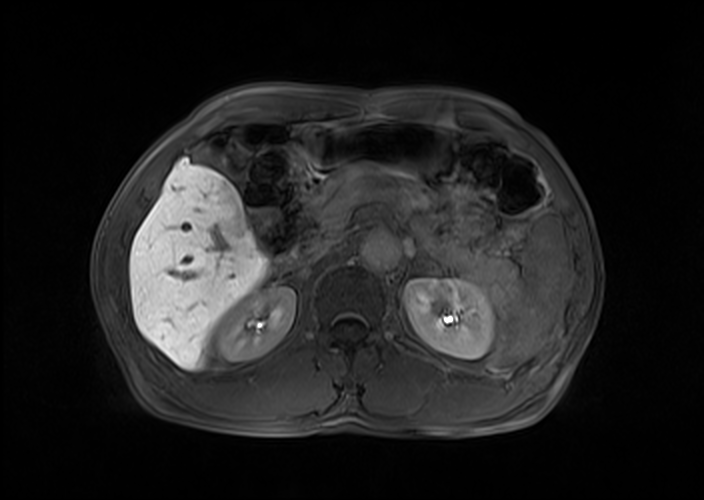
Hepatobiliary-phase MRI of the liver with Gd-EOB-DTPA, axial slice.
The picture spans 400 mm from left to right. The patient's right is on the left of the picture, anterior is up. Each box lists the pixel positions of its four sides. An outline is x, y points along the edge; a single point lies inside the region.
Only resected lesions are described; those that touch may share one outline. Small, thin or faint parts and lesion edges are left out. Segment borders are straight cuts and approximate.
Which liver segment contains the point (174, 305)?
Segment VI (right posterior section, inferior).
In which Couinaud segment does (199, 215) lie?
Segment V (right anterior section, inferior).
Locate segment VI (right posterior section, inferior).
Outline (246, 256) (265, 256) (263, 277) (209, 326) (195, 369) (182, 369) (142, 335) (132, 307) (130, 266).
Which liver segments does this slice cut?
Segments V and VI.